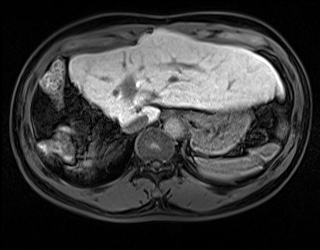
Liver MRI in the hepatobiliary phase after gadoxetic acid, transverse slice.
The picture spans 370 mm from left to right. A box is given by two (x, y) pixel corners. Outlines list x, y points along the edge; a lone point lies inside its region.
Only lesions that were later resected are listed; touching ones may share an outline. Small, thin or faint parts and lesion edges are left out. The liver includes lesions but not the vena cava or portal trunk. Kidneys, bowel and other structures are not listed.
Findings:
- Liver: outline (156, 28) (197, 42) (240, 48) (259, 55) (275, 70) (282, 92) (275, 86) (268, 99) (219, 108) (168, 105) (148, 98) (136, 107) (135, 112) (145, 105) (154, 106) (159, 109) (155, 120) (150, 122) (145, 115) (140, 115) (121, 122) (90, 100) (71, 79) (70, 62) (83, 54) (135, 46) (146, 32)
- Spleen: outline (271, 144) (276, 146) (275, 151) (269, 157) (257, 157) (255, 159) (256, 165) (245, 170) (238, 170) (232, 172) (215, 170) (203, 165) (197, 160) (198, 159) (217, 161) (250, 159) (253, 153) (255, 153)